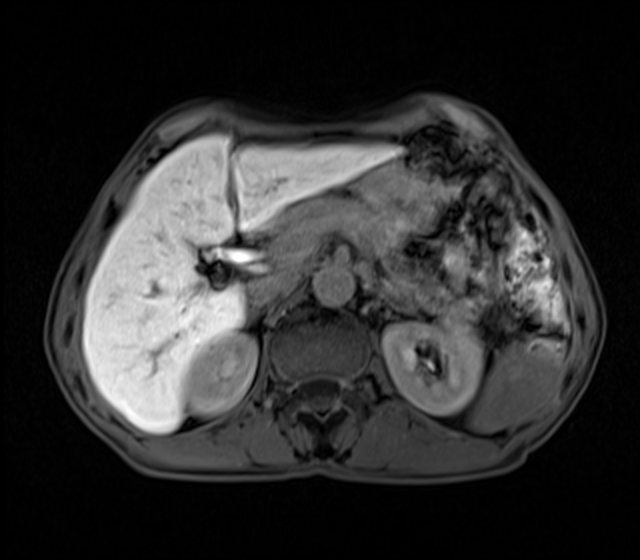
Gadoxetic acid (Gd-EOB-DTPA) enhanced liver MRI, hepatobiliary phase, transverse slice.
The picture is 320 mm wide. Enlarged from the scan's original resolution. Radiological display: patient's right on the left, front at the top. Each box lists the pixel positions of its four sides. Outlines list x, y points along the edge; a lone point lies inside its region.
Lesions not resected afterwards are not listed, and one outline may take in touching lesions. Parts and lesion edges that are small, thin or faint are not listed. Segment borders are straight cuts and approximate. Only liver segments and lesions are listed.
Segment III lies at left=232, top=144, right=405, bottom=231. Segment IV is seen at outline (208, 136) (227, 140) (225, 201) (233, 218) (233, 229) (219, 241) (208, 237) (159, 195) (142, 187) (166, 156) (188, 142). Segment V occupies outline (140, 188) (159, 196) (213, 240) (193, 248) (195, 271) (207, 286) (207, 293) (146, 293) (88, 299) (106, 246). Segment VI lies at left=84, top=292, right=247, bottom=435.